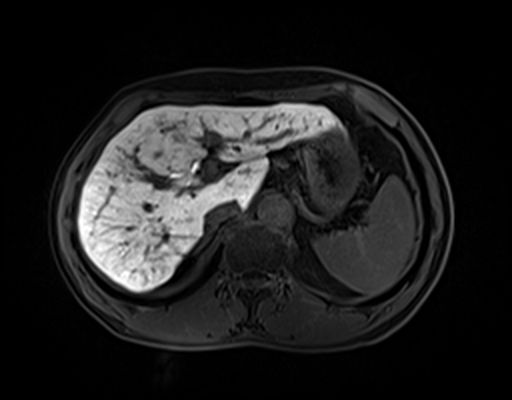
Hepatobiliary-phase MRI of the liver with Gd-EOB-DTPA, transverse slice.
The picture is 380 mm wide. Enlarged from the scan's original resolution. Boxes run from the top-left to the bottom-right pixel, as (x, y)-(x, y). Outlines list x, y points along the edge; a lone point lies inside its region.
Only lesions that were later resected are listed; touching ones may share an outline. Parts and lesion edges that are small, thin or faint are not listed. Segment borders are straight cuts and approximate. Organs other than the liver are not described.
Segment 1 occupies outline (254, 158) (265, 158) (267, 169) (249, 203) (245, 207) (240, 207) (237, 201) (214, 203) (212, 184) (235, 170) (242, 162). Segment 3 occupies outline (276, 104) (323, 106) (337, 118) (337, 123) (311, 135) (290, 139) (281, 147) (272, 147) (261, 157) (245, 161) (224, 159) (222, 154) (228, 149) (230, 140) (212, 129) (208, 106). Segment 4: outline (162, 106) (207, 106) (211, 129) (204, 129) (199, 136) (199, 143) (205, 150) (205, 155) (191, 165) (184, 165) (151, 133) (132, 123) (142, 112). Segment 7 lies at outline (82, 206) (149, 206) (205, 210) (205, 213) (199, 237) (181, 254) (173, 273) (165, 281) (149, 289) (134, 291) (110, 277) (88, 255) (80, 235). Segment 8: outline (130, 124) (151, 134) (187, 166) (181, 176) (185, 178) (183, 185) (177, 175) (150, 175) (149, 183) (156, 190) (177, 188) (180, 194) (195, 196) (211, 186) (215, 205) (209, 209) (82, 205) (84, 186) (106, 146).
This slice passes through no resected lesion.